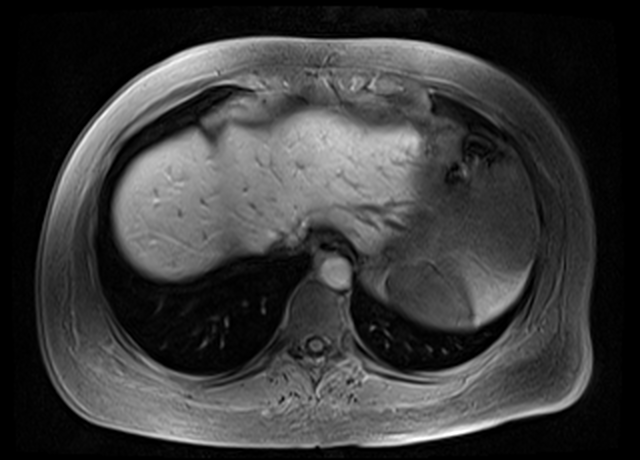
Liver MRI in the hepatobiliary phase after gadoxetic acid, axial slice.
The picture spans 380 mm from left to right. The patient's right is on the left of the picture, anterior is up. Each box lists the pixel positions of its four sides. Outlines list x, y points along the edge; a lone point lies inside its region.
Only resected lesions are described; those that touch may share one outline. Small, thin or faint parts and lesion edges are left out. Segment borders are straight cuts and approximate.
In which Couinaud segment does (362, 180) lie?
Segment II (left lateral section, superior).
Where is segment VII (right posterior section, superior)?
Outline (144, 266) (209, 267) (206, 267) (205, 269) (194, 273) (193, 275) (186, 275) (185, 277) (178, 277) (177, 279) (166, 279) (165, 277) (156, 277) (155, 275) (148, 273) (145, 269) (142, 269).
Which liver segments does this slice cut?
Segments II, IV, VII and VIII.
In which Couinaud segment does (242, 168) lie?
Segment IV (left medial section).
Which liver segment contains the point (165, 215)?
Segment VIII (right anterior section, superior).